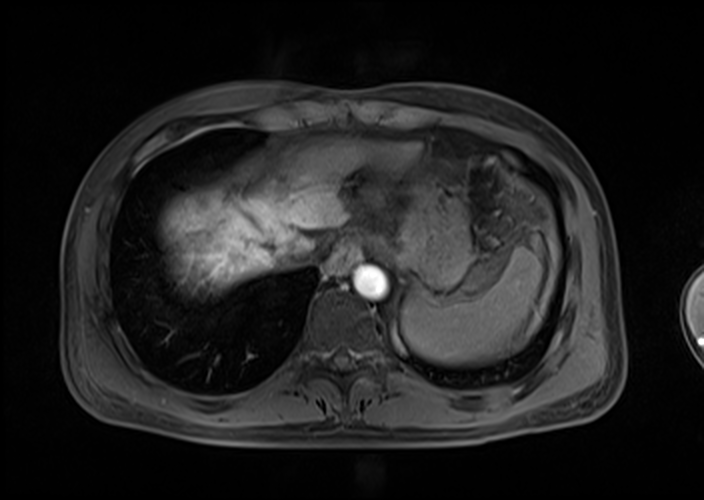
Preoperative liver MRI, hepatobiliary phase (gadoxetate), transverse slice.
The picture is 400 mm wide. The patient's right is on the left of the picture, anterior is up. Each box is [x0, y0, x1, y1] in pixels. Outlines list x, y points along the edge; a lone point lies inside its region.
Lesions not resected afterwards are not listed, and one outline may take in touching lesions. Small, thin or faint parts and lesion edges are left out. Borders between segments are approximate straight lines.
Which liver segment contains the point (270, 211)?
Segment IV.
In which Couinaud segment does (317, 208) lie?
Segment II.
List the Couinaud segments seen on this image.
Segments II, IV and VIII.
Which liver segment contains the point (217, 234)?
Segment VIII.